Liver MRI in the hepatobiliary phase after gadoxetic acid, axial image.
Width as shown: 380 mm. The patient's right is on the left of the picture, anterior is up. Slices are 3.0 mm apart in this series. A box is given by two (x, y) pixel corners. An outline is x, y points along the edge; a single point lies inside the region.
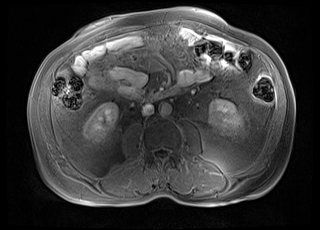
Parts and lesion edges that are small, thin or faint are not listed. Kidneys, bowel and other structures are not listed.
{"right paraspinal musculature": "(99, 165)-(156, 198)", "left paraspinal musculature": "(168, 163)-(225, 196)"}